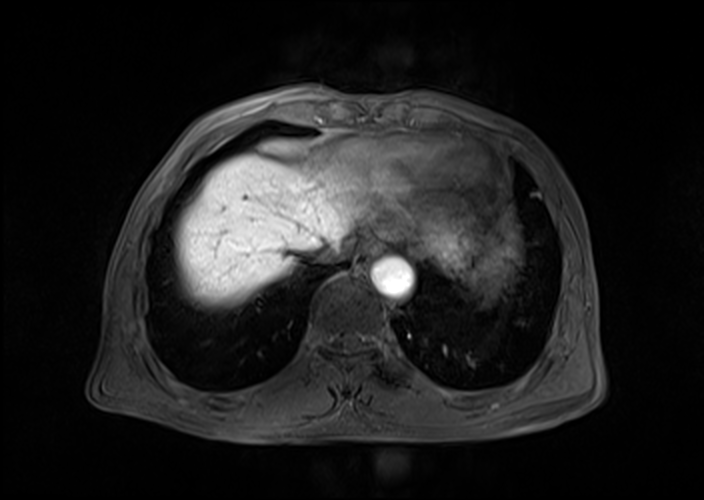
Gd-EOB-DTPA MRI, hepatobiliary phase, before liver resection, transverse slice.
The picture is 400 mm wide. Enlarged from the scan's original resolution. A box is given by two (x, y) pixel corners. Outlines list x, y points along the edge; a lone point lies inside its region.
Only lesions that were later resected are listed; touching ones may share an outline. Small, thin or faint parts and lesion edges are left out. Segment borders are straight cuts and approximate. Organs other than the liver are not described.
S2: outline (336, 160) (357, 162) (353, 194) (355, 215) (351, 220) (351, 231) (341, 239) (338, 239) (336, 217). S4 is seen at outline (272, 158) (282, 164) (295, 164) (302, 160) (335, 160) (335, 241) (322, 241) (316, 226) (308, 219) (300, 200) (290, 191). S7 lies at outline (180, 238) (198, 244) (293, 254) (295, 263) (289, 273) (258, 287) (247, 299) (231, 305) (216, 305) (196, 299) (190, 293) (176, 261) (174, 240). S8 is seen at outline (244, 150) (263, 150) (269, 154) (289, 191) (299, 200) (307, 219) (315, 226) (321, 243) (310, 247) (309, 251) (282, 253) (184, 241) (183, 237) (174, 239) (180, 208) (192, 197) (204, 174) (230, 154).